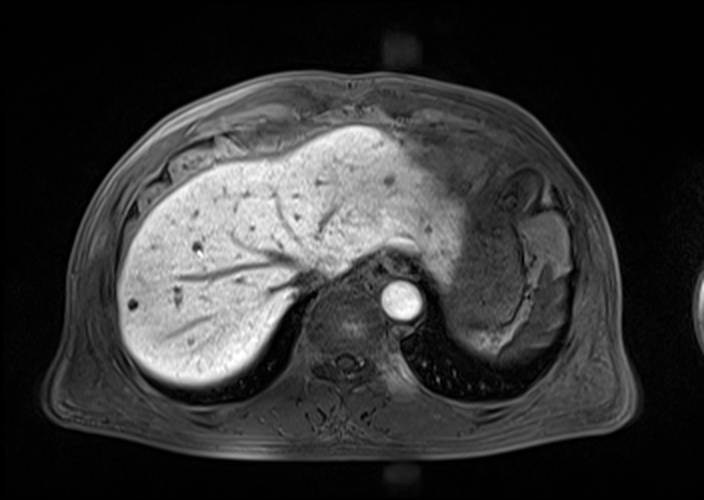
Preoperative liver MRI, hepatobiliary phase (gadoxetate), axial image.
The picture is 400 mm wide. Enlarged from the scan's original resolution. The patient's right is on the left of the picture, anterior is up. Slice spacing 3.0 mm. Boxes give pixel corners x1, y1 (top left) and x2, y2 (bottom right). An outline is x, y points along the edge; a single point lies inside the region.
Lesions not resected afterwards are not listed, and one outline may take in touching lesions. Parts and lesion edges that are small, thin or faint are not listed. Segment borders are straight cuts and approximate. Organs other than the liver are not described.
Segment I: outline 320,258 345,258 351,260 351,263 345,271 337,275 328,275 314,265 314,262. Segment II lies at outline 350,126 373,128 391,140 416,168 437,182 446,198 461,208 459,251 447,281 432,273 419,251 391,243 378,245 355,259 320,257 304,146 320,136. Segment IV lies at outline 302,146 319,244 319,259 311,267 298,269 290,265 176,193 214,166 275,160. Segment VII is seen at outline 286,284 293,290 291,301 261,347 245,365 215,381 180,383 166,379 148,369 130,351 122,335. Segment VIII lies at outline 174,192 297,269 285,285 122,333 118,284 130,246 146,218.
No lesion that was later resected is cut by this slice.